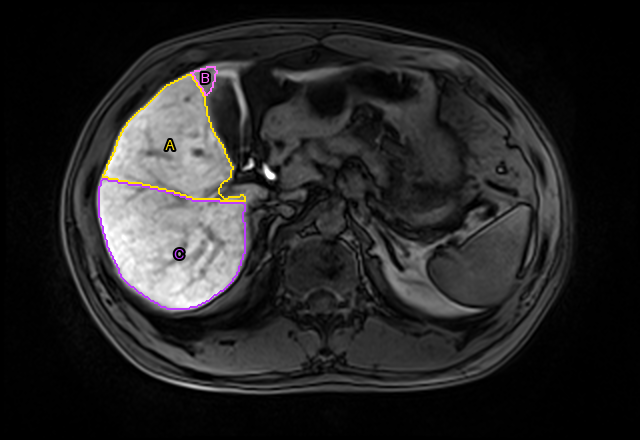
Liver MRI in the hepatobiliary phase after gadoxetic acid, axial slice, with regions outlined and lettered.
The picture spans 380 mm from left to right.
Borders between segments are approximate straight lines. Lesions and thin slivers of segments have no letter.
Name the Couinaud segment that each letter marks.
A: segment 5
B: segment 4
C: segment 6